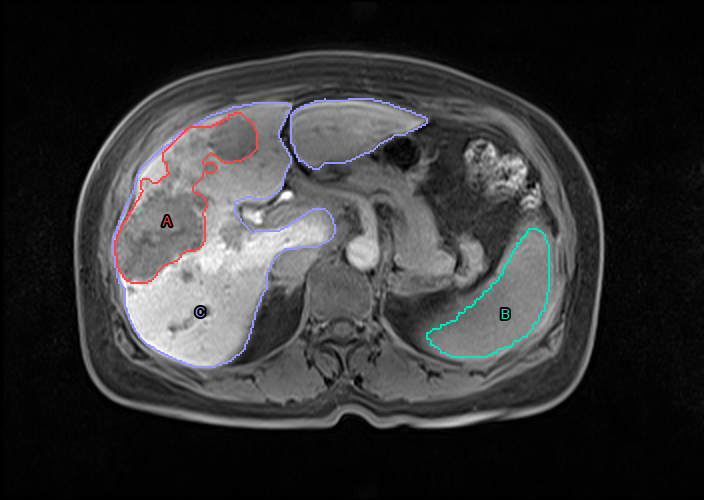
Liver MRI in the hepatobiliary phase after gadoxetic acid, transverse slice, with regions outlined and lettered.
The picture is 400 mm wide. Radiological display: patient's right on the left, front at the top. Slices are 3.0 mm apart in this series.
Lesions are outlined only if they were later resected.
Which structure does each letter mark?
A: liver lesion (later resected)
B: spleen
C: liver